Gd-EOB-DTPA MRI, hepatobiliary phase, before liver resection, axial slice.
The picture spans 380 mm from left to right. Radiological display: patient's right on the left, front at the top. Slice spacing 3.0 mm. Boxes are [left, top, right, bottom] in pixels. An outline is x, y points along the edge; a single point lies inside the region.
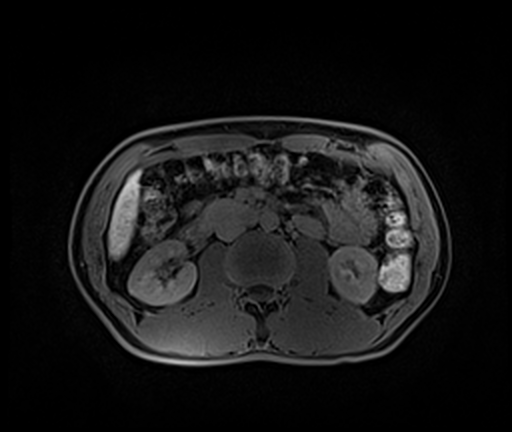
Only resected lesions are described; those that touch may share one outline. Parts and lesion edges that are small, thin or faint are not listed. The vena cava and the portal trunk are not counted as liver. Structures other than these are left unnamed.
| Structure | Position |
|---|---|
| liver | outline 136,172 139,175 137,176 135,217 131,222 129,239 123,253 114,255 110,251 110,226 112,225 114,208 128,178 |
| right paraspinal muscle group | outline 216,304 231,304 238,314 255,320 253,337 241,353 226,351 221,355 208,355 205,351 178,351 154,343 140,329 146,314 181,314 195,318 202,312 213,310 |
| left paraspinal muscle group | outline 296,300 309,302 332,316 379,322 379,325 367,341 355,347 322,349 311,353 282,353 270,343 266,326 272,316 287,312 290,304 |
No resected lesion lies on this slice.